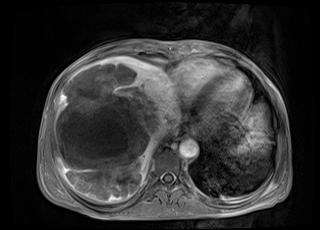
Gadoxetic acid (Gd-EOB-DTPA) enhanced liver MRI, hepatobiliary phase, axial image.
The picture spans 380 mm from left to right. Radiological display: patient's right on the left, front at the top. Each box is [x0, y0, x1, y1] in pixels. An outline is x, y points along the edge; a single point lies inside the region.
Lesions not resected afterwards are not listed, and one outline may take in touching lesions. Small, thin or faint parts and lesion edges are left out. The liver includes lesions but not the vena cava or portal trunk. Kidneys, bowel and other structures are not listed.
Located structures:
- Liver: outline 116,57 129,57 141,60 152,67 157,68 170,81 175,95 179,101 180,112 177,120 167,128 166,131 155,144 146,162 140,186 130,196 117,202 91,201 72,191 65,184 56,168 52,145 52,123 54,110 58,93 71,76 93,61 and outline 262,105 266,106 267,122 271,138 270,147 264,151 252,152 244,155 237,151 250,138 253,116
- Lesion: outline 106,62 158,70 168,82 174,100 169,125 148,143 142,154 145,157 141,169 146,161 146,165 140,186 117,202 91,201 80,196 65,184 55,165 53,122 64,86 78,72; longest diameter 177 mm here